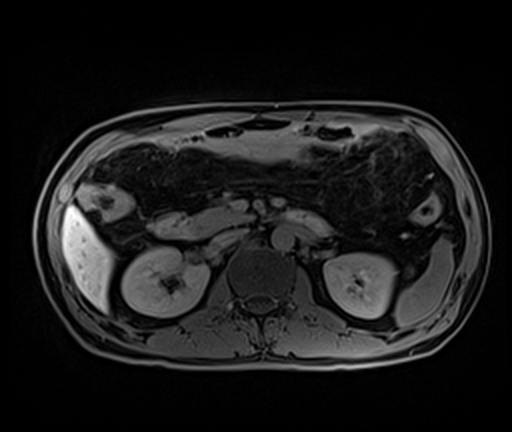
Liver MRI in the hepatobiliary phase after gadoxetic acid, axial image.
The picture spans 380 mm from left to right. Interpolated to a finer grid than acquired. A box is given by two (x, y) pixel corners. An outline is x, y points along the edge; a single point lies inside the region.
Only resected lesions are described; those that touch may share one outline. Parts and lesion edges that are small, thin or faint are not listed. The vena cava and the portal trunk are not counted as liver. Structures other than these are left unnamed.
{"liver": "outline (68, 208) (75, 208) (81, 214) (99, 243) (109, 252) (111, 269) (105, 286) (105, 311) (96, 307) (82, 293) (68, 265) (62, 243) (64, 218)", "spleen": "outline (440, 240) (447, 240) (453, 248) (453, 269) (445, 291) (439, 303) (430, 309) (425, 317) (409, 325) (400, 325) (396, 319) (398, 302) (428, 271) (434, 259) (434, 246)", "right paraspinal musculature": "outline (236, 320) (243, 320) (248, 326) (255, 326) (257, 330) (253, 355) (180, 355) (156, 349) (148, 343) (148, 338) (152, 334) (164, 330) (179, 330) (180, 334) (191, 334) (196, 328) (235, 324)", "left paraspinal musculature": "outline (280, 320) (303, 320) (308, 328) (325, 328) (344, 338) (365, 334) (385, 342) (385, 347) (371, 353) (274, 353) (274, 344) (266, 339) (266, 330)"}
No resected lesion lies on this slice.